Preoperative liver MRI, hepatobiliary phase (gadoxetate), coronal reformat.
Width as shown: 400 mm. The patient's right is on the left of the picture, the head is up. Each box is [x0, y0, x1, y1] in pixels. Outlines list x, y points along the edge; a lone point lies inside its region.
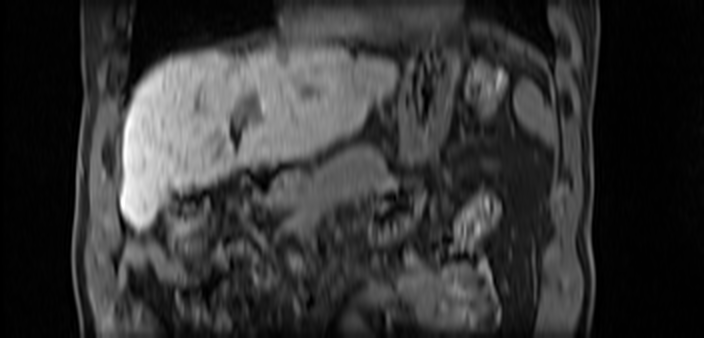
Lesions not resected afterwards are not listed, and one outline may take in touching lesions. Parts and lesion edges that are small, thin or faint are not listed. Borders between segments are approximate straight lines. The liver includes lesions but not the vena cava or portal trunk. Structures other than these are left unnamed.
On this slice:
- Liver: outline 321,42 340,42 347,53 371,63 390,63 399,75 385,98 373,101 361,125 301,157 239,163 236,173 223,173 210,189 171,189 155,220 135,231 120,209 120,149 138,85 150,70 195,53 220,53 242,63 253,53 272,48 290,53 292,48 318,48
- Spleen: outline 523,79 533,80 541,104 545,107 549,117 546,131 533,131 530,126 522,125 522,117 516,109 516,91